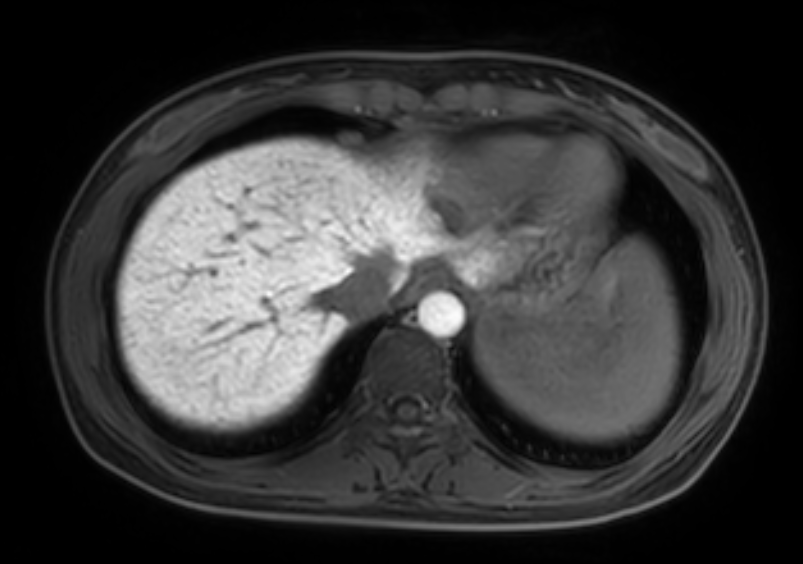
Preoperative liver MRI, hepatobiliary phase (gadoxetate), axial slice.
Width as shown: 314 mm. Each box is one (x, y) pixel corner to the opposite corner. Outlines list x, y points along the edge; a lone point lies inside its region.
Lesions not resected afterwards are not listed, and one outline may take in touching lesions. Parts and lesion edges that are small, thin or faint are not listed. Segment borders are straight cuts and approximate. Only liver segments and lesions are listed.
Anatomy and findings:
- Segment 2: (411, 206)
- Segment 4: (301, 178)
- Segment 7: (228, 365)
- Segment 8: (207, 240)
- Focal liver lesion: (425, 164) to (487, 236); in segment 2; 30 mm across on this slice; darker than the surrounding parenchyma